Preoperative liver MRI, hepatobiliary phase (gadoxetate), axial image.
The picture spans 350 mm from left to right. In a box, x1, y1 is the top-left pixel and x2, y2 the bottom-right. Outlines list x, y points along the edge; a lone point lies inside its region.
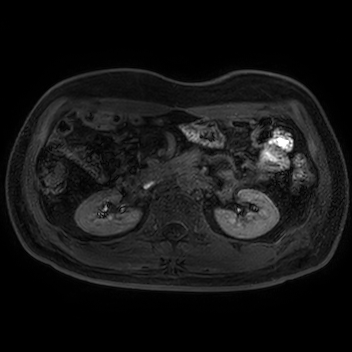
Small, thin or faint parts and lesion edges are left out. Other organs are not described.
The right paraspinal muscle group occupies x1=75 y1=241 x2=172 y2=268. The left paraspinal muscle group lies at x1=178 y1=241 x2=275 y2=271.